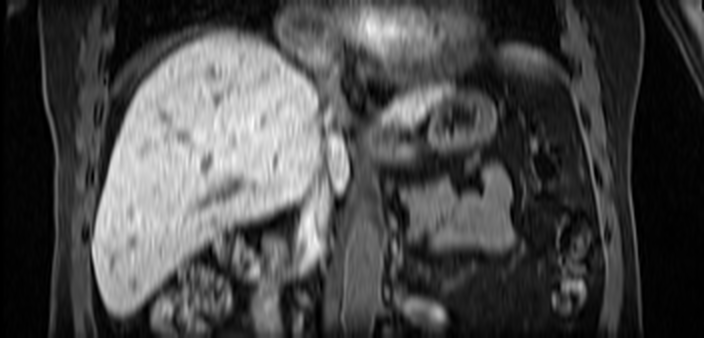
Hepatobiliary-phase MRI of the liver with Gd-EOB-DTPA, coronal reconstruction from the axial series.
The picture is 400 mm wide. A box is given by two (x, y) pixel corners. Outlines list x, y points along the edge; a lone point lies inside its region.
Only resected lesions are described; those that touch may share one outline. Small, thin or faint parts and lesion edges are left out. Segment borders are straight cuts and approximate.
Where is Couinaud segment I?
Outline (315, 126) (321, 137) (341, 133) (349, 183) (333, 189) (323, 163) (317, 178) (309, 180) (311, 188) (303, 199) (291, 200) (296, 194) (298, 165) (286, 154) (292, 153) (298, 138).
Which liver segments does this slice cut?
Couinaud segments I, II, IV, V, VI and VIII.
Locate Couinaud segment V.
Outline (117, 137) (296, 137) (297, 146) (285, 154) (297, 165) (295, 194) (260, 221) (245, 221) (242, 226) (219, 231) (199, 252) (173, 268) (157, 289) (149, 289) (142, 300) (105, 300) (92, 262) (90, 239) (96, 236) (94, 223).
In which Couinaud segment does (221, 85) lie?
Couinaud segment VIII.